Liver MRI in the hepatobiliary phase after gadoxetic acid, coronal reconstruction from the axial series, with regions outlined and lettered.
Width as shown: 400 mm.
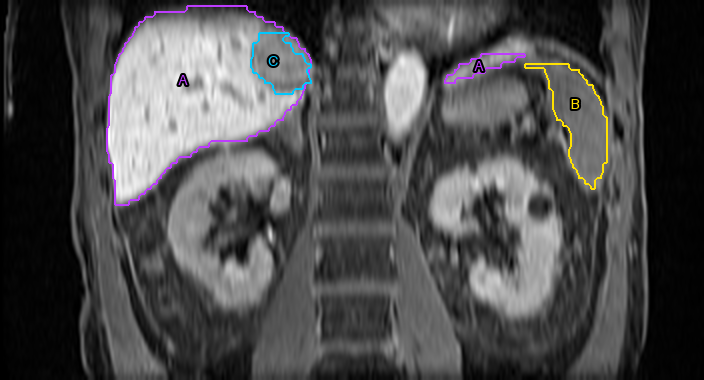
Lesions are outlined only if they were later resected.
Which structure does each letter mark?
A: liver
B: spleen
C: liver lesion (later resected)